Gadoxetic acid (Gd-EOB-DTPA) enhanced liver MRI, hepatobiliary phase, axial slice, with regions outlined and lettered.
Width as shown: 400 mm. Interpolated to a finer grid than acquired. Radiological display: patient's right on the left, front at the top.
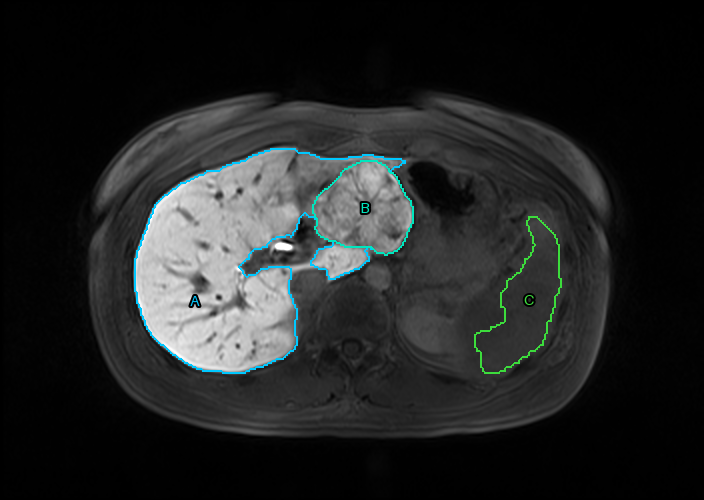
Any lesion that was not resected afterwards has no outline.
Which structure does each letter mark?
A: liver
B: liver lesion (later resected)
C: spleen